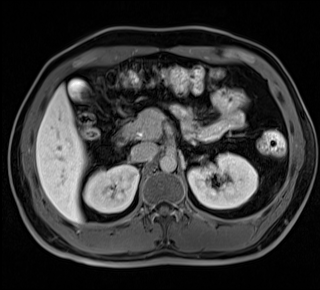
Liver MRI in the hepatobiliary phase after gadoxetic acid, transverse slice.
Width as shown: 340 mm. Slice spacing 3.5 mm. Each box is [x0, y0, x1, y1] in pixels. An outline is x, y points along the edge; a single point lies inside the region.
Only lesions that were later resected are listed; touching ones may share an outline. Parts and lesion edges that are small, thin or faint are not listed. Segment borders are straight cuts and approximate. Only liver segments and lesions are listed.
Segment V lies at outline 60,86 64,88 72,115 72,122 82,151 37,151 36,143 39,128 49,103. Segment VI is seen at outline 37,152 82,152 83,164 76,189 76,204 80,215 79,221 74,221 66,217 48,197 38,171.
No lesion that was later resected is cut by this slice.